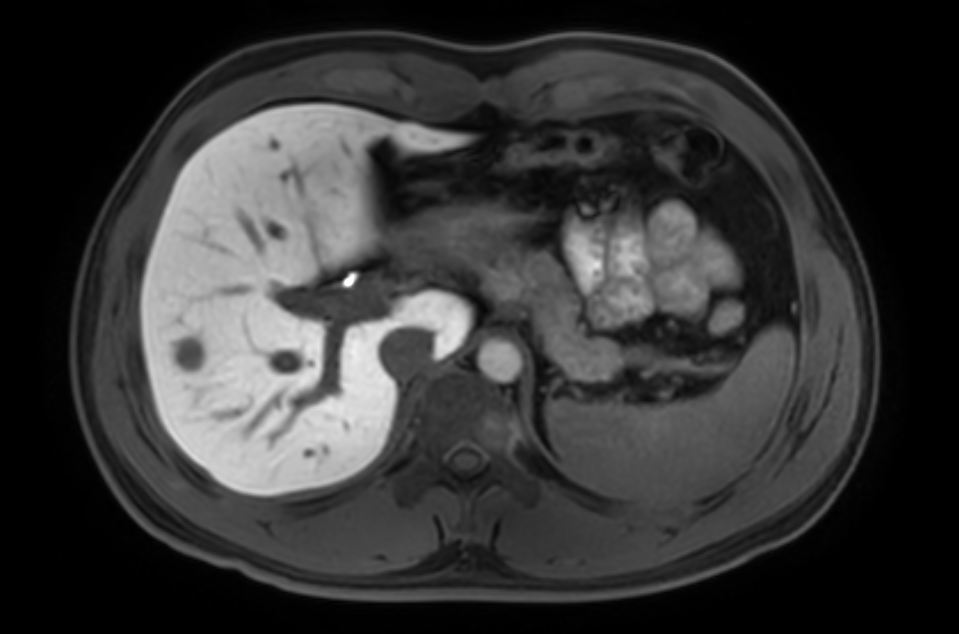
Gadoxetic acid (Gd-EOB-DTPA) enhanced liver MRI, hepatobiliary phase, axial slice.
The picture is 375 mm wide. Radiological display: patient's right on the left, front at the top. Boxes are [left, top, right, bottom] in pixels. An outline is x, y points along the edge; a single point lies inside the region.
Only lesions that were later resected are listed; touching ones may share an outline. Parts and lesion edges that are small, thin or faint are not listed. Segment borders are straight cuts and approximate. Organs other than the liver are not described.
Couinaud segment I is seen at outline 425,290 454,294 463,299 472,312 472,323 465,339 458,348 442,357 434,353 434,340 426,330 420,330 419,327 395,327 394,330 388,330 384,325 384,319 397,303. Couinaud segment III occupies outline 381,118 399,120 400,123 417,123 425,127 433,127 434,130 465,134 467,138 465,142 449,149 409,151 397,145 392,138 381,133. Couinaud segment IV: outline 292,104 337,104 380,116 383,135 367,148 374,241 348,261 329,263 203,147 242,120. Couinaud segment V lies at outline 201,148 328,262 307,282 279,286 273,292 273,300 283,310 323,328 321,359 294,355 146,359 141,337 146,264 173,184 and outline 370,322 383,322 387,328 378,344 378,359 340,359 349,328. Couinaud segment VI: outline 148,360 321,360 322,392 338,387 340,360 380,360 394,383 390,428 374,458 339,481 275,494 240,492 212,476 171,437 157,410. Focal liver lesion: outline 185,338 195,338 200,340 202,344 204,364 202,369 195,373 187,373 173,362 173,347 176,346 176,342, lying in Couinaud segment V with extension into Couinaud segment VI, measuring 15 mm on this slice, hypointense to the surrounding liver.